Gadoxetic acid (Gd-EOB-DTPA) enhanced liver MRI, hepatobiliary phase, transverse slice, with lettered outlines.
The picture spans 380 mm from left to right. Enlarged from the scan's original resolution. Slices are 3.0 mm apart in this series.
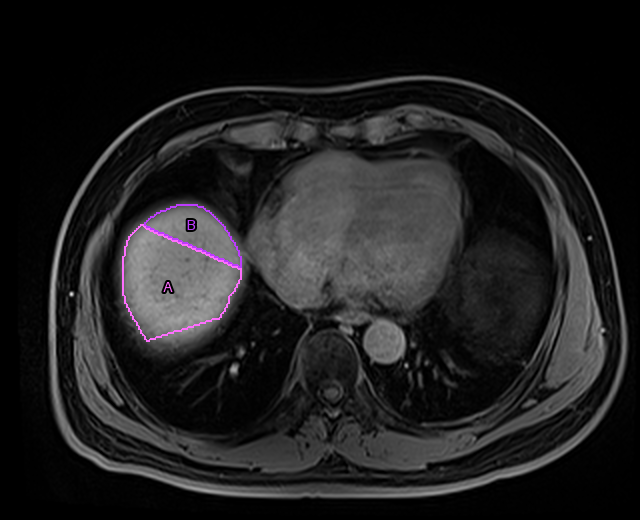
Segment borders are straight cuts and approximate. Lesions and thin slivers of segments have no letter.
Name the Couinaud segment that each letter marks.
A: segment VIII
B: segment IV